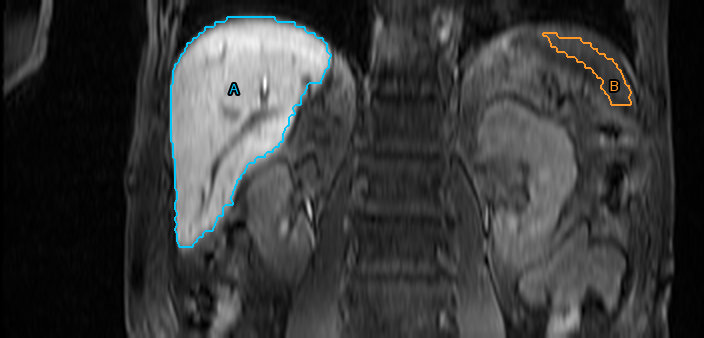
Liver MRI in the hepatobiliary phase after gadoxetic acid, coronal reformat, with regions outlined and lettered.
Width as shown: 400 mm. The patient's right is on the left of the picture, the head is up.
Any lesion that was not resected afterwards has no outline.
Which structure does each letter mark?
A: liver
B: spleen